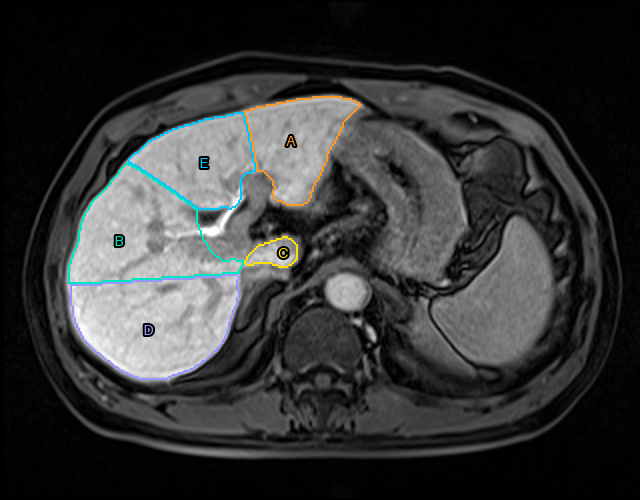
Gadoxetic acid (Gd-EOB-DTPA) enhanced liver MRI, hepatobiliary phase, axial slice, with regions outlined and lettered.
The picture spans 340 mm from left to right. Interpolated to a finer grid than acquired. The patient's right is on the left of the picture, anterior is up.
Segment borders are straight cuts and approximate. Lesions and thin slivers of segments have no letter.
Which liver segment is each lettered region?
A: segment 3
B: segment 8
C: segment 1
D: segment 7
E: segment 4